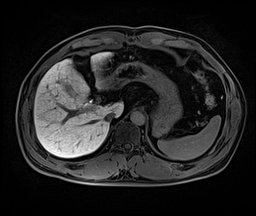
Preoperative liver MRI, hepatobiliary phase (gadoxetate), transverse slice.
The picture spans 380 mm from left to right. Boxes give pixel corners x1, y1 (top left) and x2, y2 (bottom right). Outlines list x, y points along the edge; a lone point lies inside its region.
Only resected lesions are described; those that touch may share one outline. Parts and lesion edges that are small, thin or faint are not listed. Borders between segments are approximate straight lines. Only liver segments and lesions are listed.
{"segment I": "x1=101 y1=102 x2=123 y2=116", "segment III": "outline 103,52 108,52 110,53 110,55 102,62 99,67 98,75 103,82 103,87 98,88 96,86 96,74 92,66 91,57 95,54", "segment IV": "outline 65,59 71,60 72,67 82,77 88,86 89,91 86,98 45,76 46,73 55,64", "segment VII": "outline 101,119 108,123 108,129 106,135 101,143 94,150 88,153 71,157 56,155 47,150 43,146 37,135 38,133", "segment VIII": "outline 44,76 47,79 84,98 85,101 91,108 100,107 102,112 105,115 100,119 37,133 34,120 34,105 38,86"}
No resected lesion lies on this slice.